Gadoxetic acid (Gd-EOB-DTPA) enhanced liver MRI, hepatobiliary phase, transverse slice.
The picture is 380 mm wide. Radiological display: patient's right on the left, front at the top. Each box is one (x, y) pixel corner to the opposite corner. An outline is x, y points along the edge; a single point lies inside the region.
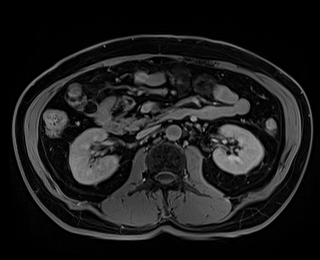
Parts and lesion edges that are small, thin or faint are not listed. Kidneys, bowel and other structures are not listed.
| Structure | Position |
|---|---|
| right paraspinal muscle group (erector spinae) | (102, 191) to (162, 225) |
| left paraspinal muscle group (erector spinae) | (168, 191) to (230, 224) |